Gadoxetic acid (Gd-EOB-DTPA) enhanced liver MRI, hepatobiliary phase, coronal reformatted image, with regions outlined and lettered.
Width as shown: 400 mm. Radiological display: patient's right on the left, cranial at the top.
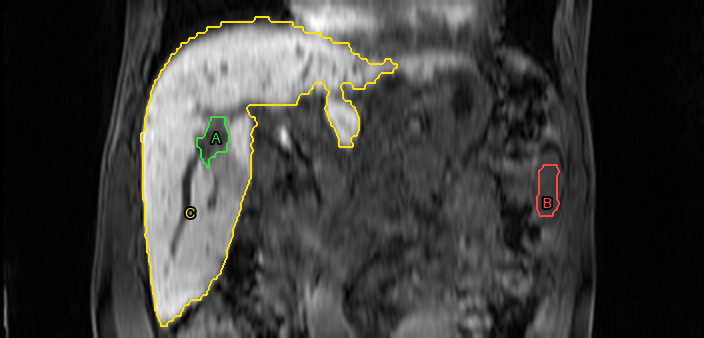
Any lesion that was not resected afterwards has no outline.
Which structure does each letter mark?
A: hepatic lesion (later resected)
B: spleen
C: liver